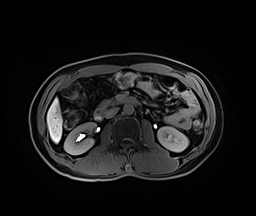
Preoperative liver MRI, hepatobiliary phase (gadoxetate), transverse slice.
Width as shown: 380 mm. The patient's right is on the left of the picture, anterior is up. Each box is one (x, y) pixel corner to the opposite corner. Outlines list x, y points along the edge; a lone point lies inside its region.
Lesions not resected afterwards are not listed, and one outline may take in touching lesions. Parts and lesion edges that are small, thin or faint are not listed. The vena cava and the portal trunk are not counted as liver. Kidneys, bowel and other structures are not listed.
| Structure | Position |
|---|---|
| liver | (47, 98) to (62, 142) |
| right back muscle group (paraspinal) | (74, 153) to (125, 172) |
| left back muscle group (paraspinal) | (130, 151) to (178, 172) |
No resected lesion lies on this slice.